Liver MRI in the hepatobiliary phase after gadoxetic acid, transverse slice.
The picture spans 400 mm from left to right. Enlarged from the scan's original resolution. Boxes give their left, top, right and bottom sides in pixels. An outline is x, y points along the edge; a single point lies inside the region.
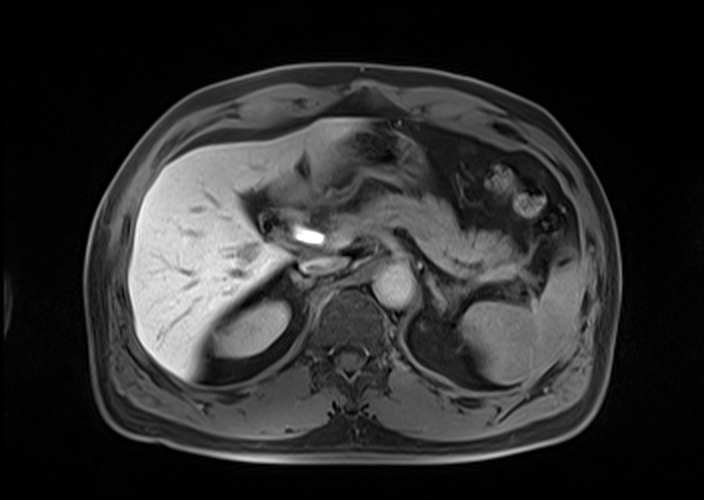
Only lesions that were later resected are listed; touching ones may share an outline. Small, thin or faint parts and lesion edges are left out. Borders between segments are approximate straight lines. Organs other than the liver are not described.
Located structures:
- S3: left=294, top=118, right=369, bottom=175
- S4: outline (278, 136) (293, 136) (301, 156) (297, 167) (267, 187) (252, 189) (241, 197) (192, 153) (200, 146) (210, 144) (269, 142)
- S5: outline (186, 152) (191, 152) (239, 194) (239, 207) (259, 239) (285, 252) (287, 259) (283, 265) (267, 273) (128, 271) (142, 200) (158, 172)
- S6: outline (128, 272) (269, 273) (265, 283) (240, 295) (221, 314) (199, 348) (197, 375) (193, 381) (182, 381) (152, 359) (136, 337)
This slice passes through no resected lesion.